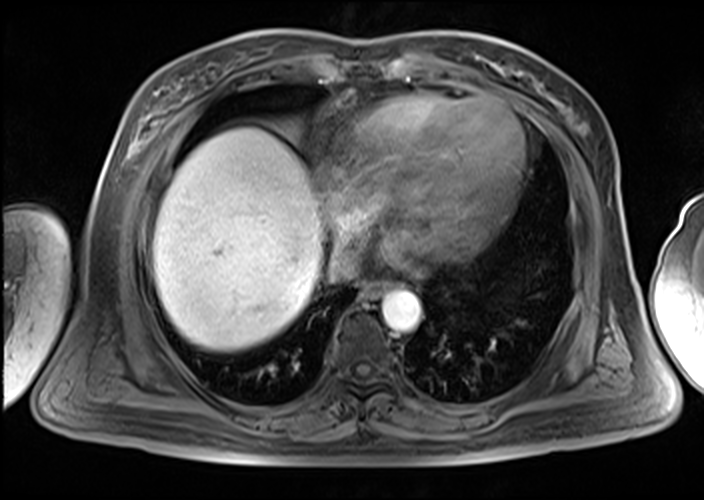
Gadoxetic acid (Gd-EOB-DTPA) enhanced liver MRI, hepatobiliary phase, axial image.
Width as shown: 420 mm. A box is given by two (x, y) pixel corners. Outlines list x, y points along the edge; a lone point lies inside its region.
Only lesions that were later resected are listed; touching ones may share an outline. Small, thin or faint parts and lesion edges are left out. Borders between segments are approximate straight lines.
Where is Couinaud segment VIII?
Outline (182, 166) (191, 168) (198, 176) (221, 186) (234, 198) (317, 246) (307, 289) (297, 293) (164, 305) (156, 271) (156, 226) (164, 196).
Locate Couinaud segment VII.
Outline (298, 292) (305, 293) (283, 323) (263, 337) (233, 345) (198, 341) (176, 323) (166, 307).
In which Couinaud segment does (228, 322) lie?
Couinaud segment VII.
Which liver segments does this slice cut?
Couinaud segments IV, VII and VIII.
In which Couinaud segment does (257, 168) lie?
Couinaud segment IV.